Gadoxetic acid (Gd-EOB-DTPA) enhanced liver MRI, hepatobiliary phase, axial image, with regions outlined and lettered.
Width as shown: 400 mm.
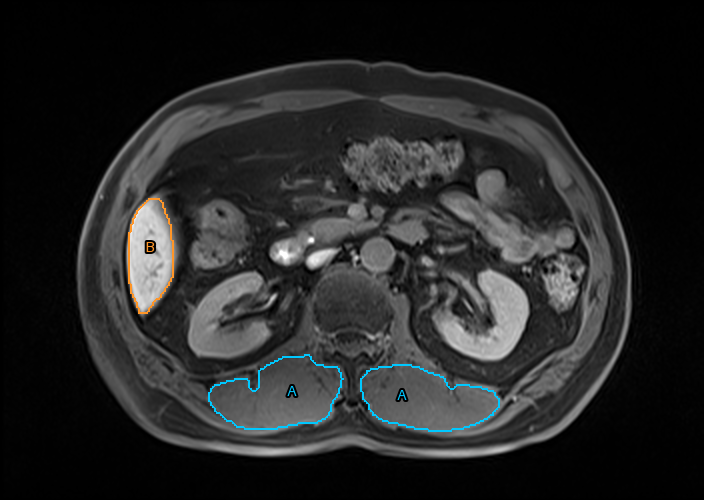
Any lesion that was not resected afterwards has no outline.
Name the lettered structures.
A: paraspinal muscle group
B: liver